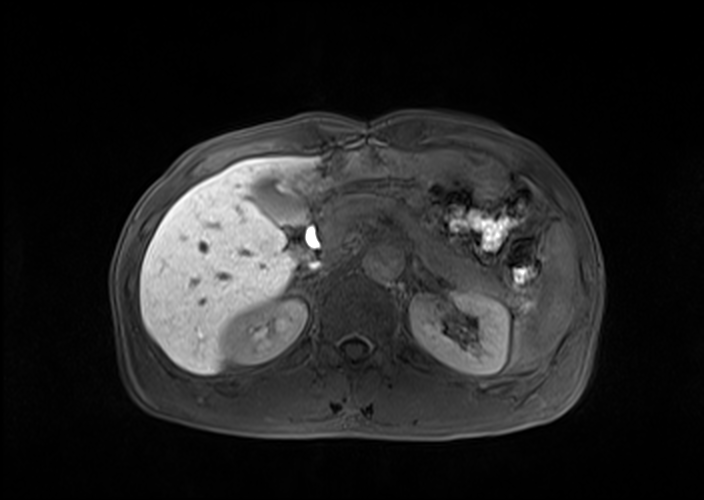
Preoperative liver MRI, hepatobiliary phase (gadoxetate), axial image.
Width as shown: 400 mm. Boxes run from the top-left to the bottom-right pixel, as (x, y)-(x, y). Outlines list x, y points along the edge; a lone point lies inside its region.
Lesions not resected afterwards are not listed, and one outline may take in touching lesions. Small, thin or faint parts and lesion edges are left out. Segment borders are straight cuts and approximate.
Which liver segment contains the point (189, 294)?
Segment VI.
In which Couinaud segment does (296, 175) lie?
Segment IV.
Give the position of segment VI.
Outline (156, 228) (287, 276) (287, 289) (281, 295) (234, 317) (223, 330) (221, 373) (198, 375) (178, 367) (164, 355) (142, 323) (140, 268).
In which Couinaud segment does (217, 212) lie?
Segment V.
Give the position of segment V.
Outline (222, 170) (231, 170) (245, 184) (253, 205) (285, 232) (287, 243) (283, 249) (295, 258) (295, 267) (289, 275) (264, 269) (158, 227) (176, 198) (196, 182).
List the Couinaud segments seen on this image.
Segments IV, V and VI.